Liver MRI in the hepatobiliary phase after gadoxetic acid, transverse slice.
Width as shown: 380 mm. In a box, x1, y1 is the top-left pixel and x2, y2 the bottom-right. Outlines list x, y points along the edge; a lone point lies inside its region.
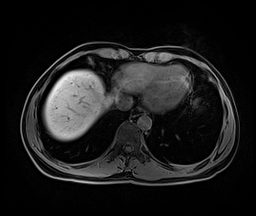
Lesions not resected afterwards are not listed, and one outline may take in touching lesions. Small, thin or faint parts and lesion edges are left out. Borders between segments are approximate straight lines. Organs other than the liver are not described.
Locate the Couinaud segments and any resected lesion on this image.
Segment 4: (88, 75). Segment 7 lies at (59, 127). Segment 8 is seen at (70, 95).
This slice passes through no resected lesion.